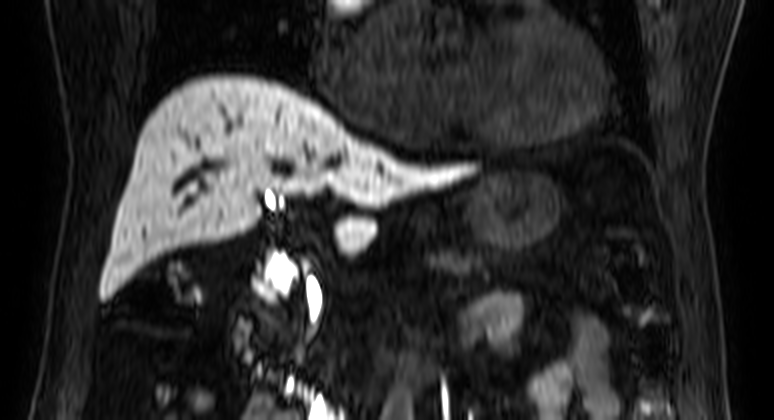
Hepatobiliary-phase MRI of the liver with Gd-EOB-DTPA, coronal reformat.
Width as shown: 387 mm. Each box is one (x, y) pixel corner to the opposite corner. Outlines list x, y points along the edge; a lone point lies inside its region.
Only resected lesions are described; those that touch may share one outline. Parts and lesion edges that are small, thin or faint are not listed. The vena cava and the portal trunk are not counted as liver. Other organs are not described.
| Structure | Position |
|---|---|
| liver | outline 213,72 272,76 293,96 316,100 359,140 409,160 470,164 471,170 455,175 450,183 430,187 423,183 422,191 403,191 366,211 328,187 322,191 262,188 261,210 250,227 210,243 169,247 162,255 145,259 144,267 103,299 100,285 142,125 171,92 and outline 349,220 366,220 373,225 373,238 358,251 347,251 342,246 340,233 |
No resected lesion lies on this slice.